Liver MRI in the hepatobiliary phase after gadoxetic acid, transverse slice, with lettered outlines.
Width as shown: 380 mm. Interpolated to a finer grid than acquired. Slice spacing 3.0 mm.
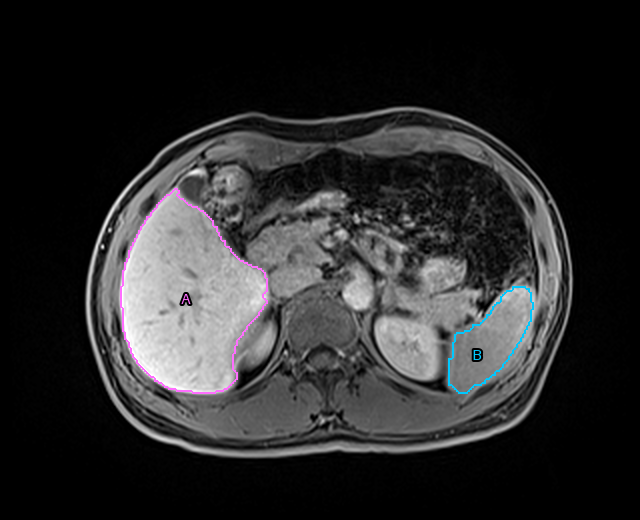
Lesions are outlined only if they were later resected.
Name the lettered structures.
A: liver
B: spleen